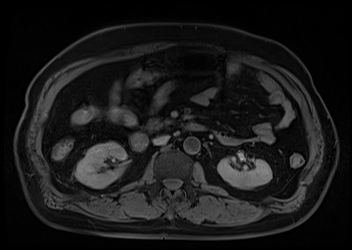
Gd-EOB-DTPA MRI, hepatobiliary phase, before liver resection, axial image.
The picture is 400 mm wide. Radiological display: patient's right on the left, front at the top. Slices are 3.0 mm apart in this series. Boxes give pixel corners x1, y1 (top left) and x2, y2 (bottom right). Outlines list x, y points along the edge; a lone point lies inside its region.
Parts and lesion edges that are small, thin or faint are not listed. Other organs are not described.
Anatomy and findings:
- Right paraspinal muscle group: outline 130,193 142,194 146,203 149,205 154,200 160,199 165,204 165,210 159,216 150,219 142,217 112,219 92,213 88,210 88,205 92,202 111,200 112,202 117,203 123,196
- Left paraspinal muscle group: outline 202,197 211,197 226,202 252,206 259,210 259,214 251,220 230,224 217,223 214,220 206,218 199,223 194,223 179,215 176,210 178,204 188,202 190,203 190,206 194,208